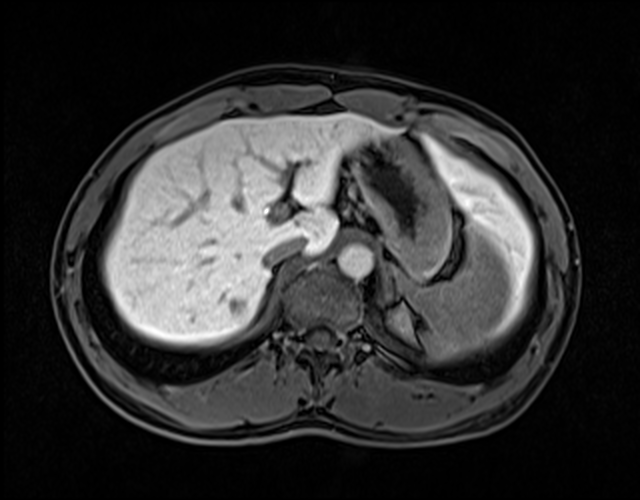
Gd-EOB-DTPA MRI, hepatobiliary phase, before liver resection, transverse slice.
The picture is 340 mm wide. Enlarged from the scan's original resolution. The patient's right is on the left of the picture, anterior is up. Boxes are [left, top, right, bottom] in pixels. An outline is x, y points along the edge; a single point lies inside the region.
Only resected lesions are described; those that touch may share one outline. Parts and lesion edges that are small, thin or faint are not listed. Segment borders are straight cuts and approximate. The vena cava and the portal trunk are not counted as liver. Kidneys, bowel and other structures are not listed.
{"liver": "box [106, 112, 389, 343] and outline 428,138 448,156 465,162 495,182 527,226 531,236 529,277 521,305 513,315 508,315 508,312 516,291 516,280 504,242 488,233 458,201 436,163", "spleen": "outline 472,228 483,230 507,264 511,301 503,317 487,333 474,335 473,339 446,341 434,333 424,314 402,297 396,276 403,274 409,285 420,292 438,286 447,288 470,259", "lesion": "[226, 296, 247, 317]; located in segment 7; 12 mm across on this slice; hypointense to the surrounding liver"}